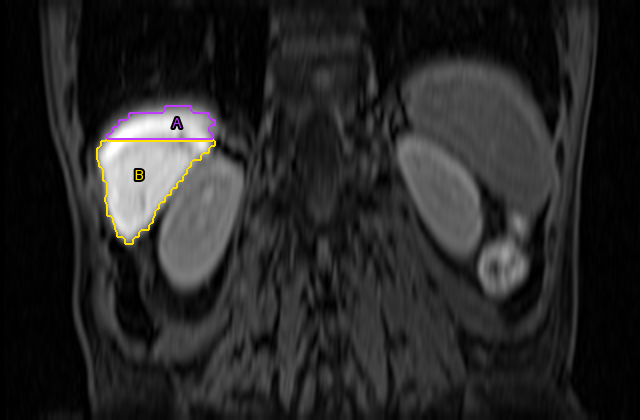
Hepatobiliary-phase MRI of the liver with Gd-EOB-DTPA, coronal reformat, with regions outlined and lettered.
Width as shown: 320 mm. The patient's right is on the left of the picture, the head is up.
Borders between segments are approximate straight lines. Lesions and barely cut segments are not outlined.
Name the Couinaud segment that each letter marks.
A: segment 7
B: segment 6